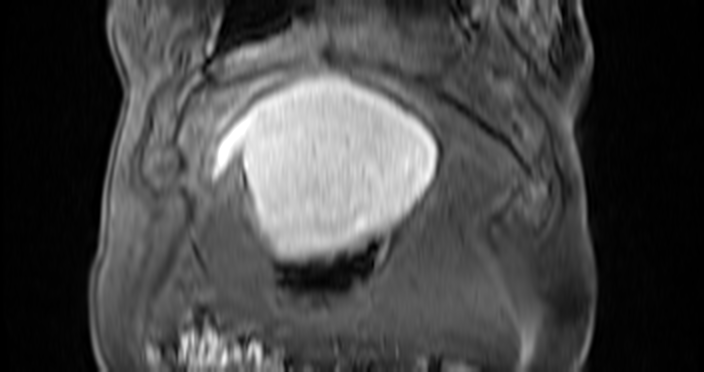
Preoperative liver MRI, hepatobiliary phase (gadoxetate), coronal reformatted image.
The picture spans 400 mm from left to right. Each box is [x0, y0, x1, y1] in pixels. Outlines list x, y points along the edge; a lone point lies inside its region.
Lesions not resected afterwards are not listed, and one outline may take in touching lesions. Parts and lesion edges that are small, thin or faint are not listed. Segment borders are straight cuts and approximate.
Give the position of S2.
Outline 299,76 350,76 353,81 368,87 371,93 382,93 385,99 394,99 403,110 412,110 419,121 246,121 249,105 262,105 269,93 278,93 281,87 296,81.
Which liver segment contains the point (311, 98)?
S2.
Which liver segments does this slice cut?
S2, S3 and S4.
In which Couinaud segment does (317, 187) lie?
S3.